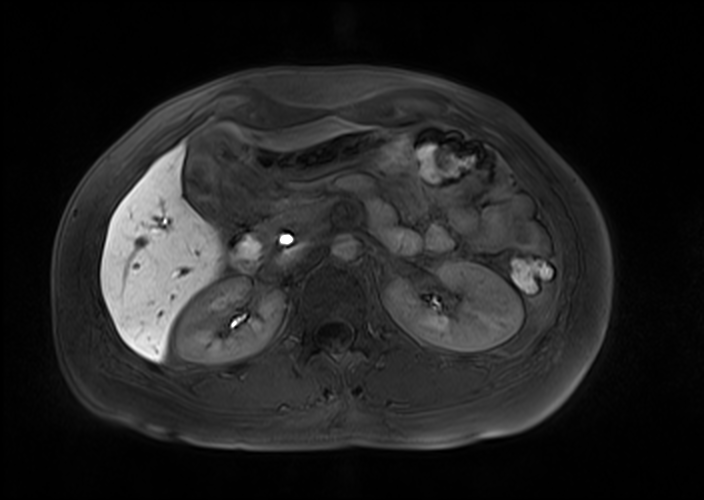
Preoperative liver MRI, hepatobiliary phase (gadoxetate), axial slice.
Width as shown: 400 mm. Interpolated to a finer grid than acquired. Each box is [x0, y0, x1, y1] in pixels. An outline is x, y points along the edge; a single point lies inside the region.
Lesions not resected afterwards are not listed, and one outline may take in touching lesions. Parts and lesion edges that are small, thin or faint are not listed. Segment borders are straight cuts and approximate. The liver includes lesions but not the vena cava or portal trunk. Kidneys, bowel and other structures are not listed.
The liver is seen at outline 184,142 181,197 219,236 219,261 211,281 196,289 175,314 163,355 159,359 150,359 128,345 120,335 104,299 100,264 112,216 126,194 158,158. The right paraspinal muscle group lies at (276, 383). The left paraspinal muscle group is seen at (406, 381).
This slice passes through no resected lesion.